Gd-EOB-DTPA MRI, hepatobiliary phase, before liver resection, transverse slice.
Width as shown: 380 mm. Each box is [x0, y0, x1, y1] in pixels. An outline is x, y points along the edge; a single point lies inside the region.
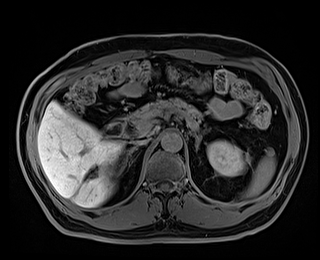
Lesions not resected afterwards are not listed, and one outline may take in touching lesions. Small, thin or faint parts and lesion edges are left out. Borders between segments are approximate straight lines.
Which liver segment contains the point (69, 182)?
Segment VI.
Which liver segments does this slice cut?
Segments V and VI.
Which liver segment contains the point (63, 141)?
Segment V.